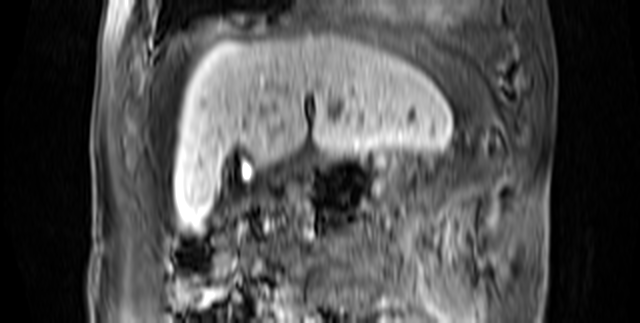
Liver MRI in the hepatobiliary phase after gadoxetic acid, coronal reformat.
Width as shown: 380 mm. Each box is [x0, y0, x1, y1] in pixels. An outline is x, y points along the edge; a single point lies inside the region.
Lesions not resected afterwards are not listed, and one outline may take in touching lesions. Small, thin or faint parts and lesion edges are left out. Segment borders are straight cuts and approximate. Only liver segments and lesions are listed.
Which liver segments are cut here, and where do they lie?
S2 occupies outline 327,35 348,35 350,40 366,40 368,45 378,45 380,50 390,50 393,56 399,56 401,61 415,66 417,71 421,71 421,74 429,79 317,80 324,59. S3 is seen at outline 315,80 430,80 451,117 449,139 437,150 422,150 420,145 381,145 379,150 324,150 314,139 316,102 312,82. S4 is seen at outline 283,35 324,35 325,49 303,102 305,139 287,155 258,160 240,140 228,145 218,46 221,40 242,40 247,45 249,40 281,40. S5 occupies outline 184,106 223,106 225,117 227,150 219,172 219,190 198,221 187,221 182,215 174,185. S8 lies at outline 215,45 217,46 217,54 219,56 219,69 221,71 221,89 219,94 223,105 184,105 196,66 200,64 200,61 204,59 209,50 214,49.
This slice passes through no resected lesion.